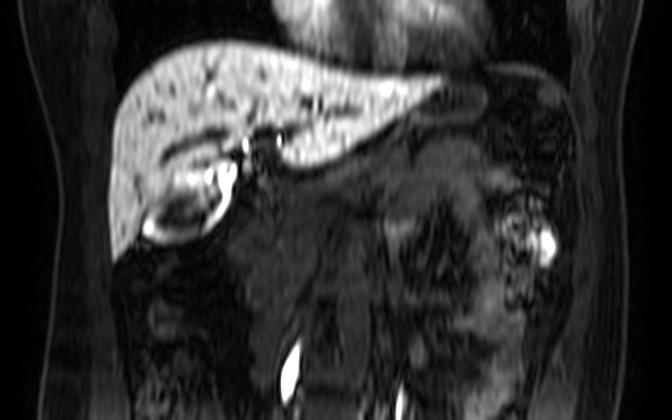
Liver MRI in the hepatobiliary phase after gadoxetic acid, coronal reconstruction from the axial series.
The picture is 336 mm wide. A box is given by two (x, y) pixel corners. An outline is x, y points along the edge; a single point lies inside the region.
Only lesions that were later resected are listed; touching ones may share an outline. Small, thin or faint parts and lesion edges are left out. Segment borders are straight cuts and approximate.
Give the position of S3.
Outline (294, 132) (373, 132) (373, 134) (365, 135) (358, 143) (347, 147) (338, 159) (325, 159) (316, 167) (291, 167) (288, 159) (280, 158) (284, 154) (282, 149) (274, 145) (279, 140) (288, 140).
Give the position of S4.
Outline (220, 40) (264, 44) (303, 60) (303, 94) (291, 127) (275, 127) (272, 123) (253, 127) (247, 137) (251, 145) (248, 151) (212, 150) (222, 134) (218, 126).
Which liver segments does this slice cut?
S2, S3, S4, S5 and S8.
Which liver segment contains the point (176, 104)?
S8.